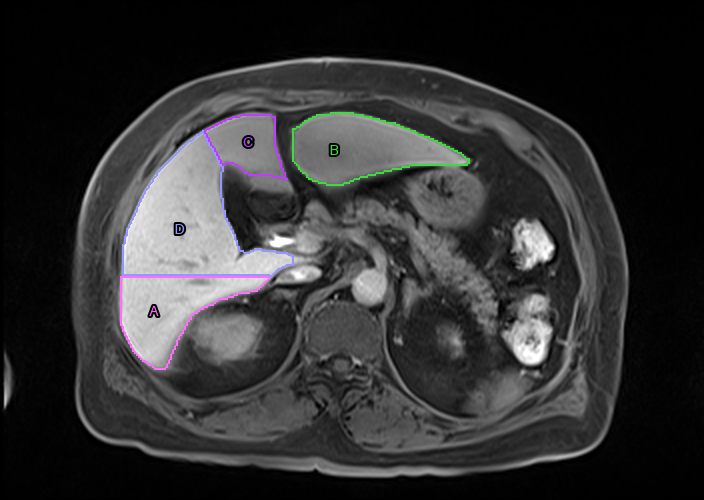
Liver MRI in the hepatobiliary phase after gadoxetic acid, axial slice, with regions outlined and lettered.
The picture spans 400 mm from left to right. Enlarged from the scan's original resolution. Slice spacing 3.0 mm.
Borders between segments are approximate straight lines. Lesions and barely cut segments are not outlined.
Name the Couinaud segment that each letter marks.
A: Couinaud segment VI
B: Couinaud segment III
C: Couinaud segment IV
D: Couinaud segment V